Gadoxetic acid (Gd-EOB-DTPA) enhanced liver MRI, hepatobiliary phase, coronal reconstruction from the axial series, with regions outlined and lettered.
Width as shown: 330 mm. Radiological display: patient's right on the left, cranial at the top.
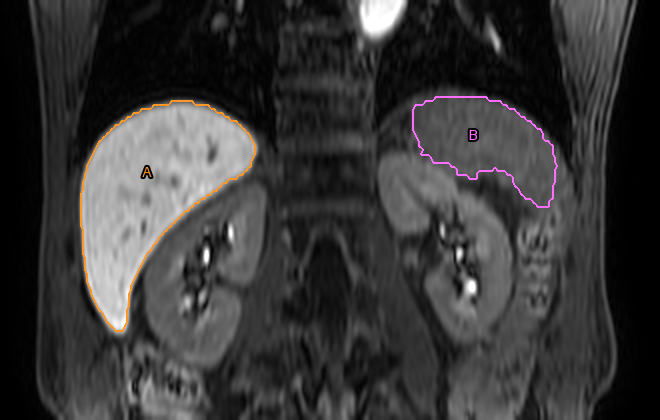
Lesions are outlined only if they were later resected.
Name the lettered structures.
A: liver
B: spleen